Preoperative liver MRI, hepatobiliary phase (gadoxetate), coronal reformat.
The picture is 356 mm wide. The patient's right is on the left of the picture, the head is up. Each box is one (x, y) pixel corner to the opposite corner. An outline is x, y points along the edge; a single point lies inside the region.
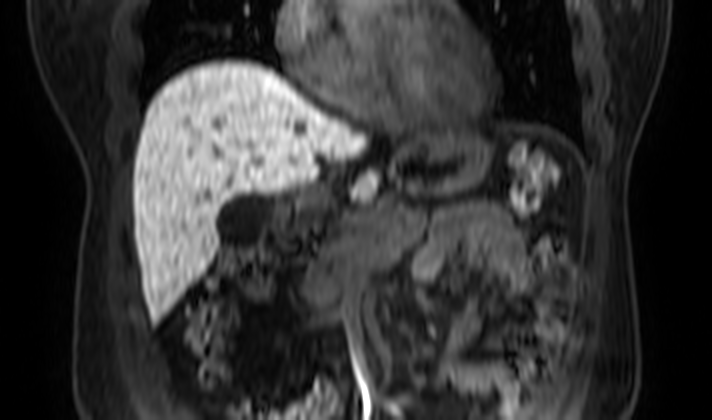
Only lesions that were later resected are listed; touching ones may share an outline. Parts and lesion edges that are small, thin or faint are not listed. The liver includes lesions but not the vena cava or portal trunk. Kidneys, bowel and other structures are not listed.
The liver lies at outline 225,60 254,64 272,72 317,112 338,120 363,142 346,159 327,159 321,155 315,161 315,174 290,187 280,191 241,191 225,199 215,221 217,246 205,270 158,319 153,319 144,294 134,222 134,169 146,113 154,97 171,80 201,64 222,64 and box (352, 173) to (375, 199).
This slice passes through no resected lesion.